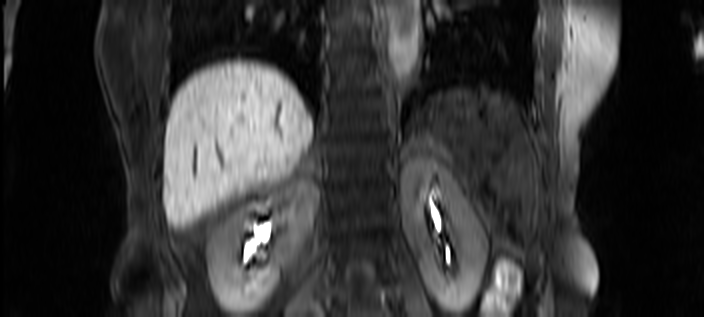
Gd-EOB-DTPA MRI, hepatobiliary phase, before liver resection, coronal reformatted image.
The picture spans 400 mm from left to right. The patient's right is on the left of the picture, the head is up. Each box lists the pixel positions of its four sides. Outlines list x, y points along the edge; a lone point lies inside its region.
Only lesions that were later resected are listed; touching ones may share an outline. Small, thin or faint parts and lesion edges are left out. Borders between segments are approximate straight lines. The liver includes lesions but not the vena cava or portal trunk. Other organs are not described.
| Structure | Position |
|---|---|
| liver | outline (217, 63) (258, 63) (261, 69) (280, 74) (311, 117) (313, 135) (282, 179) (247, 184) (228, 200) (219, 200) (214, 210) (199, 210) (188, 226) (175, 226) (166, 220) (162, 172) (170, 112) (188, 80) (203, 69) (214, 69) |
| spleen | outline (447, 90) (494, 90) (519, 117) (525, 157) (533, 170) (528, 237) (505, 237) (496, 231) (480, 196) (466, 183) (468, 175) (458, 172) (456, 149) (440, 141) (440, 128) (430, 120) (432, 96) (444, 95) |
This slice passes through no resected lesion.